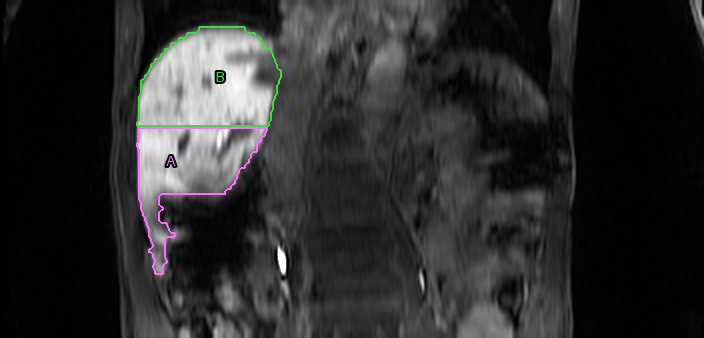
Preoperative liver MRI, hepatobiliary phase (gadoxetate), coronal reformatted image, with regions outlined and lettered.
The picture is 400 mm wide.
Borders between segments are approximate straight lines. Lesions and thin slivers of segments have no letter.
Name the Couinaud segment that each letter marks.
A: S5
B: S8